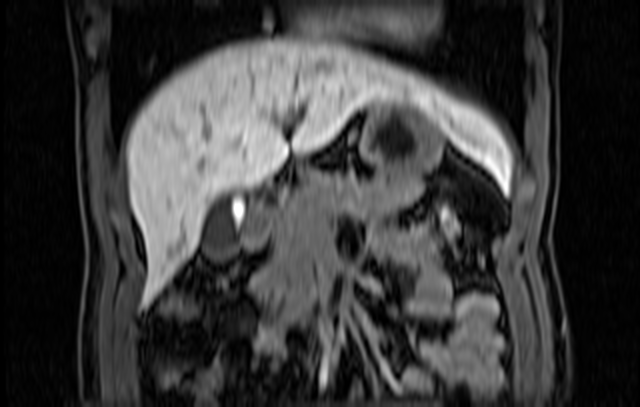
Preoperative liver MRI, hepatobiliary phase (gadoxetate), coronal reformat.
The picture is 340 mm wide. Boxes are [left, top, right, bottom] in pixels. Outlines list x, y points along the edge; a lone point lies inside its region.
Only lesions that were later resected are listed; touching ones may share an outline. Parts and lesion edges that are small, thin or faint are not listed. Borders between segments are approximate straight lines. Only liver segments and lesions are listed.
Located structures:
- Couinaud segment II: outline 311,45 350,45 353,51 381,57 395,68 418,73 457,102 476,107 483,117 429,118 418,106 367,101 346,118 307,118 304,103
- Couinaud segment III: outline 305,118 345,119 345,122 324,146 313,146 310,152 297,152 294,137 and outline 483,118 493,125 509,154 506,191 478,157 465,152 436,122 436,119
- Couinaud segment IV: outline 253,40 304,40 309,46 309,77 303,106 298,112 287,112 279,120 287,148 283,162 258,186 243,186 238,159 246,105 246,46
- Couinaud segment V: outline 130,164 238,164 241,176 240,186 234,191 221,191 209,204 201,221 197,247 146,304 148,255 142,227 130,202
- Couinaud segment VIII: outline 221,45 245,46 245,105 237,163 130,163 128,142 138,114 154,91 173,73 188,68 196,57 208,57